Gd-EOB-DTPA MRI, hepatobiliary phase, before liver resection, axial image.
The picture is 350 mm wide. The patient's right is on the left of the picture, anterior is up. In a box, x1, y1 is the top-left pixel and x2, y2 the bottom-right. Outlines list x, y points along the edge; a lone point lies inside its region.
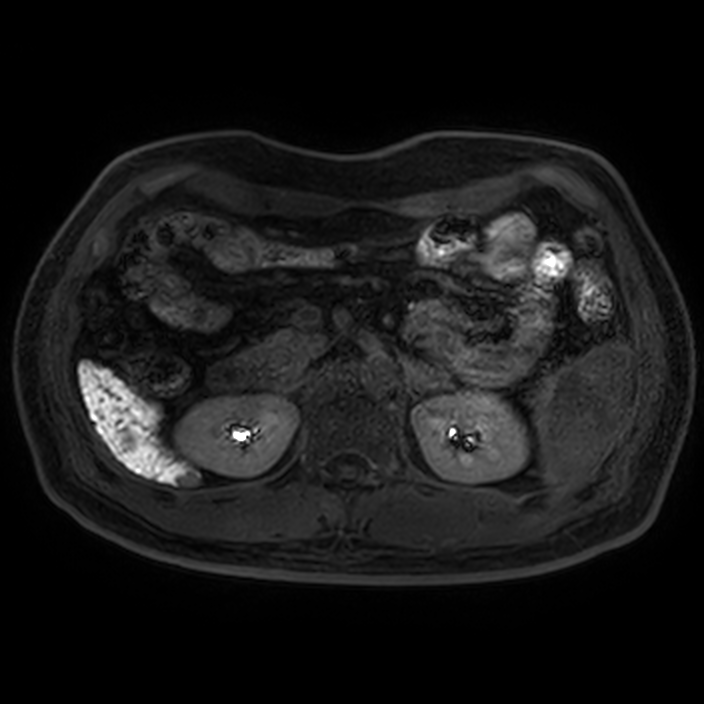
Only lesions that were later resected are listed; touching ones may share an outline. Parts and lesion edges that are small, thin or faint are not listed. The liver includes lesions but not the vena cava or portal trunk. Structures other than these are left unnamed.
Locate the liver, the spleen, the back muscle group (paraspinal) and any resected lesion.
The liver lies at outline 84,356 119,374 136,394 151,402 155,409 149,413 155,414 153,431 161,449 184,466 207,474 199,483 178,487 152,481 116,455 102,437 96,418 88,415 80,399 76,374. The spleen occupies x1=538 y1=344 x2=625 y2=487. The right back muscle group (paraspinal) is seen at x1=166 y1=482 x2=343 y2=537. The left back muscle group (paraspinal) is seen at x1=360 y1=482 x2=547 y2=545.
No resected lesion lies on this slice.